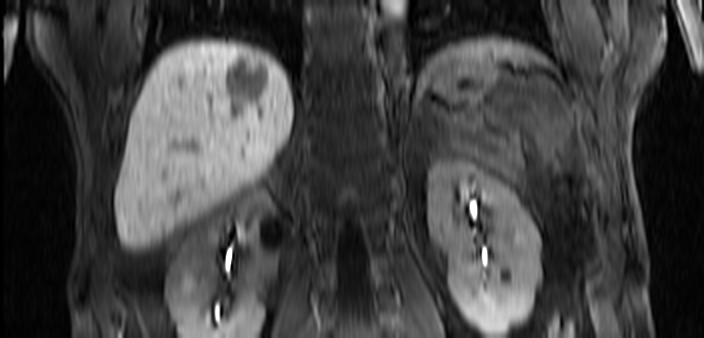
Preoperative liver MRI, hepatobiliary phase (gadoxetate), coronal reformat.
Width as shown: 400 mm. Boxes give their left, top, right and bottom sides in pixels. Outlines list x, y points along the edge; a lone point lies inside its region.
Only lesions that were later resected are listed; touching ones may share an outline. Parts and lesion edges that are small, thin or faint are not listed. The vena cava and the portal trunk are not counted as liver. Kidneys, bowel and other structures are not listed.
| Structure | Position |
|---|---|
| liver | outline (183, 42) (242, 42) (245, 48) (263, 48) (270, 53) (289, 85) (291, 125) (258, 179) (241, 184) (190, 221) (181, 221) (158, 242) (148, 247) (125, 247) (116, 220) (116, 186) (130, 122) (154, 64) |
| spleen | outline (455, 116) (479, 117) (481, 125) (485, 128) (484, 147) (479, 147) (476, 152) (458, 151) (458, 149) (454, 146) (454, 143) (450, 141) (450, 133) (448, 130) (448, 122) (453, 121) and outline (507, 74) (522, 74) (525, 79) (529, 74) (542, 74) (555, 85) (569, 130) (557, 143) (553, 157) (544, 157) (538, 151) (536, 133) (528, 115) (503, 115) (496, 109) (498, 85) (504, 83) |
| liver lesion | outline (237, 53) (260, 53) (265, 59) (269, 83) (256, 105) (230, 104) (224, 75) (232, 67); measuring 34 mm on this slice; darker than the surrounding parenchyma |